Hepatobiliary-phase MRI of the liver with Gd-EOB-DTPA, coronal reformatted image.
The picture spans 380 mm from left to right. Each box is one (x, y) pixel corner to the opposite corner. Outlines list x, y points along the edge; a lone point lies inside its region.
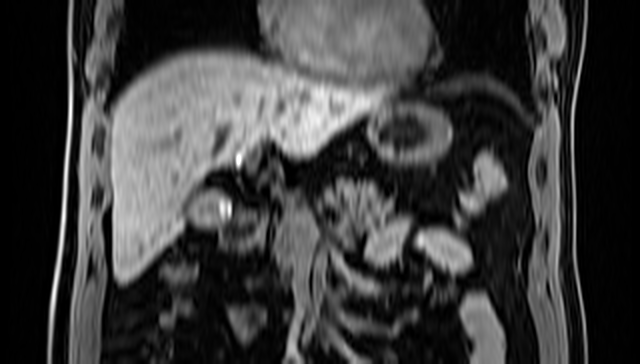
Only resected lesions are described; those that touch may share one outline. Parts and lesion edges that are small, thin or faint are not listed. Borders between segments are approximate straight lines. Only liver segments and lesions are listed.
Couinaud segment II: outline 288,76 306,76 309,81 326,81 329,86 392,86 393,89 382,105 363,110 351,125 343,125 335,135 329,135 322,146 279,146 274,140 274,132 286,99. Couinaud segment IV occupies outline 224,51 243,51 245,56 255,56 265,66 287,72 285,99 273,135 268,141 256,141 254,146 248,146 232,161 223,161 220,150 222,112 226,109 222,102 228,89. Couinaud segment V is seen at outline 112,162 217,162 187,193 181,231 128,282 118,281 112,261. Couinaud segment VIII lies at outline 178,51 223,51 227,89 221,102 225,107 221,112 219,132 221,160 112,161 112,127 120,97 143,71 148,71 159,61 166,61 168,56 176,56.
This slice passes through no resected lesion.